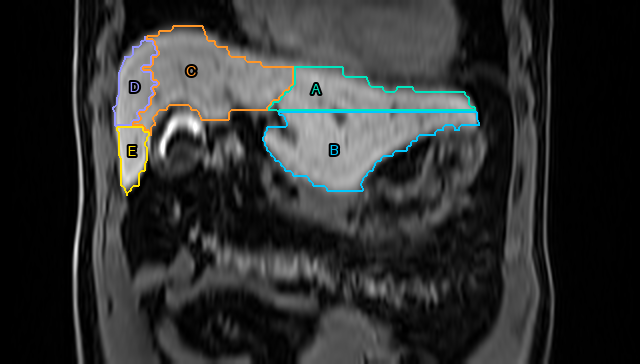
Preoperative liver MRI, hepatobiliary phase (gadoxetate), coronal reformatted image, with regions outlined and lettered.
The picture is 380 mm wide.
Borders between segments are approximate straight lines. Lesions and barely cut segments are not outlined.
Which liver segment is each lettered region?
A: segment II (left lateral section, superior)
B: segment III (left lateral section, inferior)
C: segment IV (left medial section)
D: segment VIII (right anterior section, superior)
E: segment V (right anterior section, inferior)